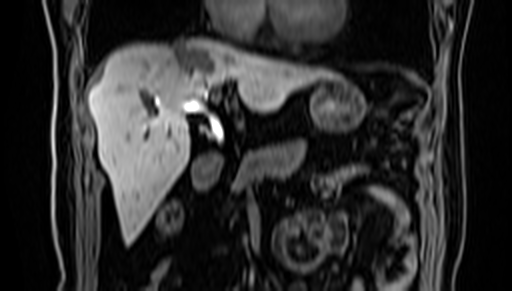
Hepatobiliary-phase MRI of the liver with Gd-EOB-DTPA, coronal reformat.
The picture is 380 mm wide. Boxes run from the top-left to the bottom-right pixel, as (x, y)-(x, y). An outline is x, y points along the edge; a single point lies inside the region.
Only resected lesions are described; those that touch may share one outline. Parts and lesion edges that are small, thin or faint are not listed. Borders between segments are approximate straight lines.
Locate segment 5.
Outline (90, 105) (151, 105) (153, 109) (156, 105) (175, 105) (183, 114) (183, 128) (189, 134) (189, 156) (181, 172) (165, 191) (151, 217) (133, 241) (124, 241) (110, 174) (106, 172) (100, 160) (98, 130).
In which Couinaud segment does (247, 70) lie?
Segment 2.
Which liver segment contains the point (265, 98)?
Segment 3.
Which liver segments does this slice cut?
Segments 2, 3, 4, 5 and 8.
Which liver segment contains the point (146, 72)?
Segment 8.
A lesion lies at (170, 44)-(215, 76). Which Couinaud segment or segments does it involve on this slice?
Segment 8, extending into segment 4.
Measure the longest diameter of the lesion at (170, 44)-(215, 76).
About 37 mm.